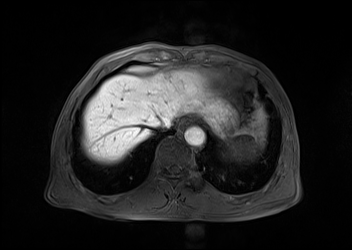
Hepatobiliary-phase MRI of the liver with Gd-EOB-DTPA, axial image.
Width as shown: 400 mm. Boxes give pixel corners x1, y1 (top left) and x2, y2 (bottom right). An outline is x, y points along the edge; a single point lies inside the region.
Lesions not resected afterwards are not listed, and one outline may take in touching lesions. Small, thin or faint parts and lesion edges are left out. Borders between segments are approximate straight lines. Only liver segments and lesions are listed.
Segment 1 lies at outline 167,119 170,119 171,120 172,120 171,121 171,125 170,126 170,127 169,128 166,128 163,126 160,126 159,123 162,121 163,121 164,120 166,120. Segment 2 is seen at outline 164,71 196,73 202,81 202,86 200,89 201,95 204,99 202,108 195,112 184,111 177,114 173,119 169,118. Segment 4: outline 162,71 163,71 164,80 166,111 168,112 168,118 163,120 161,120 156,115 149,102 144,97 140,89 137,87 130,76 130,75 133,75 136,77 151,77. Segment 7 occupies outline 83,117 98,119 99,121 106,120 107,122 113,121 114,123 147,127 150,134 146,139 137,143 120,160 96,160 87,155 82,146. Segment 8 lies at outline 125,72 129,75 143,97 148,102 155,115 161,121 156,126 140,126 114,122 113,120 99,120 98,118 83,116 87,102 99,86 111,76.
This slice passes through no resected lesion.